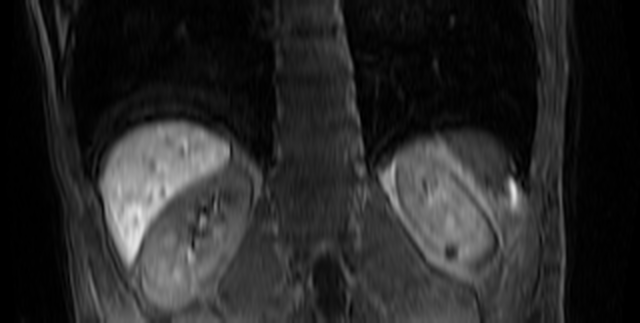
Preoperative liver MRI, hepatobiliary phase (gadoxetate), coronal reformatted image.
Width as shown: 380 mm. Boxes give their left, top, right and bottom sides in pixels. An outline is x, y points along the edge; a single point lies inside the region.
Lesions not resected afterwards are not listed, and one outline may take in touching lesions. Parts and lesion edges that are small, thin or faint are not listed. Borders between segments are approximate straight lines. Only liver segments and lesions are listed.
Segment VI occupies outline (109, 166) (217, 167) (217, 170) (210, 171) (208, 176) (200, 176) (198, 181) (191, 181) (163, 203) (157, 215) (147, 223) (137, 251) (128, 261) (116, 240) (104, 200) (102, 183). Segment VII is seen at left=110, top=121, right=227, bottom=166.